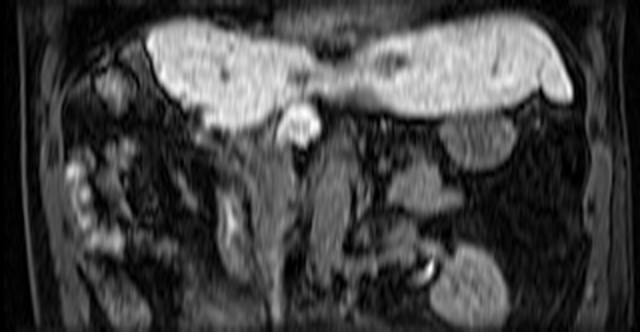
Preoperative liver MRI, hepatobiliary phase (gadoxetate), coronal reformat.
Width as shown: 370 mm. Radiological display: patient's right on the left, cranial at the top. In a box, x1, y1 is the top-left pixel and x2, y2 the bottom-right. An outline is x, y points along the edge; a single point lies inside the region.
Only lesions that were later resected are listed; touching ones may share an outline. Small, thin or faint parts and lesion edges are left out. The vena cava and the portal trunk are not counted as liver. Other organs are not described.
The liver lies at outline 464,16 529,16 555,48 571,97 555,98 537,82 512,103 411,113 385,103 372,87 313,92 319,133 295,144 278,138 280,108 255,123 208,123 202,108 160,81 148,45 163,21 206,21 217,31 296,47 311,63 299,81 310,83 322,73 348,73 385,36.
No resected lesion lies on this slice.